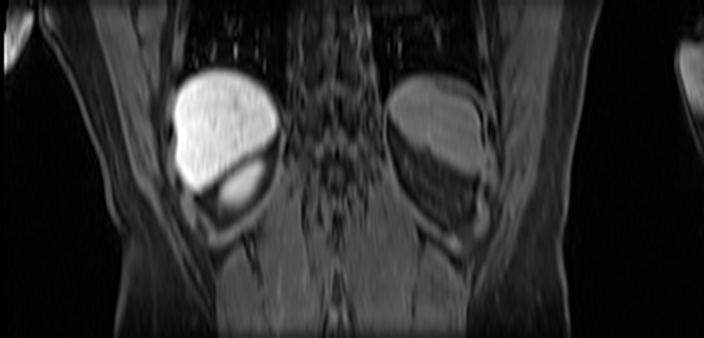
Hepatobiliary-phase MRI of the liver with Gd-EOB-DTPA, coronal reformat.
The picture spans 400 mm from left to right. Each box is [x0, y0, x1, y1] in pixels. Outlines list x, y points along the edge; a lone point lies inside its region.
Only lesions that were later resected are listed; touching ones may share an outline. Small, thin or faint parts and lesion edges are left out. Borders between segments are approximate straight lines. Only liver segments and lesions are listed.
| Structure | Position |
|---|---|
| segment 6 | (200, 157) |
| segment 7 | (220, 100) |
No lesion that was later resected is cut by this slice.